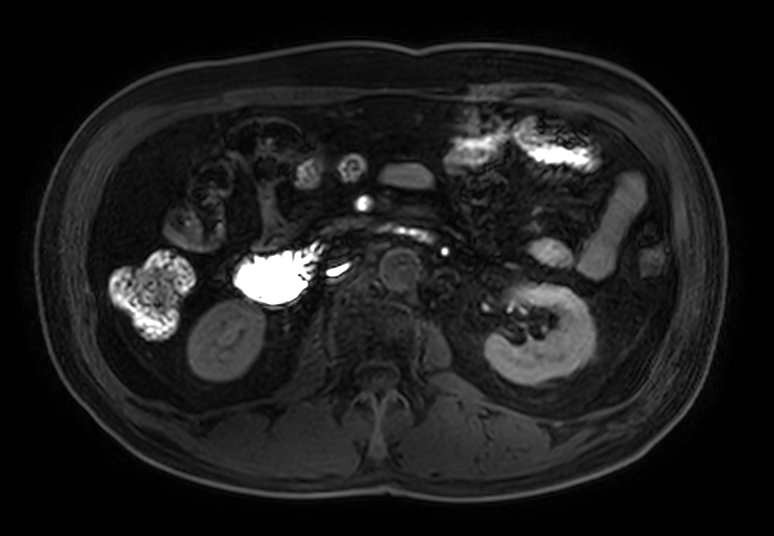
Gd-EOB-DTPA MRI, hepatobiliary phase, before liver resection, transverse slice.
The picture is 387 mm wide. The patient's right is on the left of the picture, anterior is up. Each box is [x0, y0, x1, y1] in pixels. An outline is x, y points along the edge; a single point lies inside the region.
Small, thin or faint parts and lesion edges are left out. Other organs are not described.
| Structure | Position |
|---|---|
| right paraspinal muscle group | outline 322,398 327,398 336,422 354,408 363,408 369,416 371,433 357,448 357,467 351,473 286,475 210,459 208,434 218,424 240,414 263,414 275,422 292,404 |
| left paraspinal muscle group | outline 436,394 455,398 458,406 475,410 482,418 505,414 533,424 547,436 549,453 529,467 491,475 408,471 396,457 396,444 384,435 382,420 392,408 407,408 411,419 421,424 |